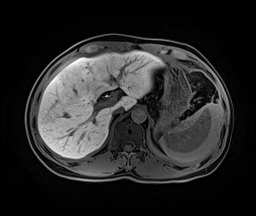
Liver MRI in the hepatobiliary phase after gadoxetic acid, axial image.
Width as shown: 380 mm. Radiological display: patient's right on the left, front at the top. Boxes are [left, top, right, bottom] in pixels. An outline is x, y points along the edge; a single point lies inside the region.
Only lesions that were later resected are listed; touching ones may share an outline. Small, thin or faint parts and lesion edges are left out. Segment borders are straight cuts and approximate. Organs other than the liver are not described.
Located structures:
- Segment I: outline 125,95 134,98 136,102 127,110 121,106 111,111 111,108 113,107 118,102 119,102 122,97 123,97
- Segment III: outline 131,50 145,50 160,58 165,66 157,67 153,71 151,77 152,82 149,89 137,100 132,96 129,96 120,87 117,86 114,89 112,89 111,82 108,53 119,53
- Segment IV: outline 103,53 107,53 111,90 103,90 100,95 63,67 67,64 71,63 76,58 96,58 100,54
- Segment V: outline 62,68 64,68 99,95 99,96 95,99 92,112 89,116 39,116 39,109 42,104 41,100 44,90 50,81 55,77 55,75 and outline 109,107 110,108 110,111 111,112 110,113 110,115 95,115 96,113 99,112 102,109 103,109 104,108 108,108
- Segment VI: outline 75,116 89,117 90,120 93,119 95,116 110,117 107,128 107,137 97,149 93,150 85,156 80,158 65,157 52,150 40,136 40,132 38,128 38,117
No lesion that was later resected is cut by this slice.